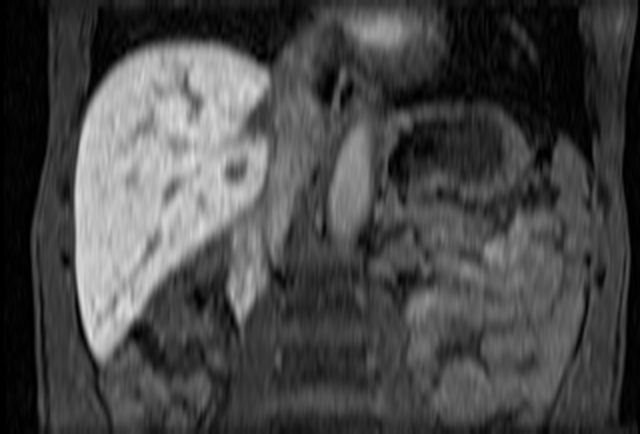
Gd-EOB-DTPA MRI, hepatobiliary phase, before liver resection, coronal reformat.
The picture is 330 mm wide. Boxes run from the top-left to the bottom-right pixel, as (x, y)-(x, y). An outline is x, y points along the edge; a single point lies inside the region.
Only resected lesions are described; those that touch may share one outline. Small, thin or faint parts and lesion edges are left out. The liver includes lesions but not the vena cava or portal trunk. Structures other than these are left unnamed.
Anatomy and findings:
- Liver: (74, 41)-(269, 365)
- Spleen: (552, 136)-(589, 196)